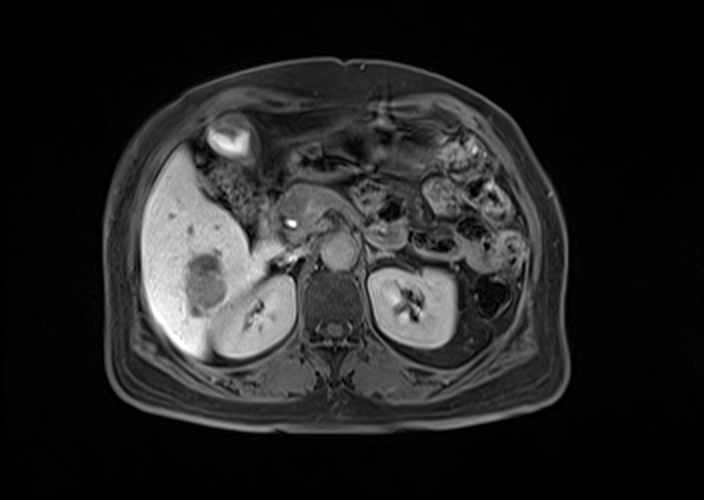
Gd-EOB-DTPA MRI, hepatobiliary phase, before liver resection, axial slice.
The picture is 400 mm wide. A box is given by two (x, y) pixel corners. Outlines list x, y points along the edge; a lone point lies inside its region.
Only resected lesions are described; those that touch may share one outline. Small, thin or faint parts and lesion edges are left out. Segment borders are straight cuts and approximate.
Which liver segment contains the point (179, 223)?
Segment V.
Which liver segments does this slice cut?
Segments V and VI.